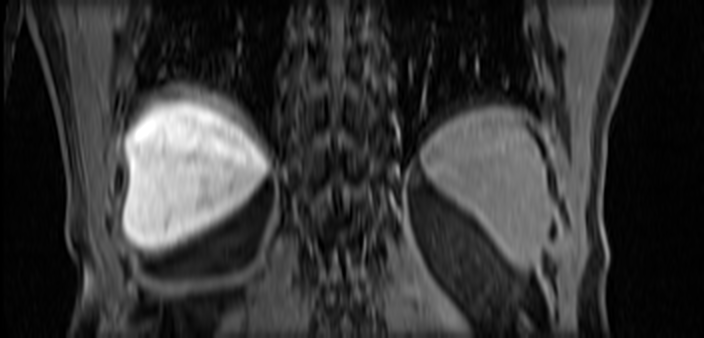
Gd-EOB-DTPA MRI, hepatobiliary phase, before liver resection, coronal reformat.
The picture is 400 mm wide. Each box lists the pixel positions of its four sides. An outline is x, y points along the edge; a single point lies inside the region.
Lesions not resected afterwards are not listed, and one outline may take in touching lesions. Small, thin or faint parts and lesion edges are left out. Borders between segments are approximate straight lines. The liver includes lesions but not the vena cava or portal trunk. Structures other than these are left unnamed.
{"liver": "outline (179, 95) (222, 106) (245, 132) (255, 133) (261, 151) (269, 154) (271, 167) (245, 204) (230, 216) (222, 216) (216, 226) (179, 242) (169, 252) (146, 252) (136, 242) (127, 242) (122, 230) (122, 207) (130, 178) (124, 143) (136, 117) (153, 100) (176, 100)", "spleen": "outline (477, 111) (514, 111) (513, 120) (525, 128) (537, 154) (539, 178) (547, 196) (545, 230) (528, 263) (511, 263) (488, 230) (488, 223) (476, 210) (467, 210) (444, 194) (444, 186) (431, 179) (424, 167) (424, 154) (436, 133)"}
No resected lesion lies on this slice.